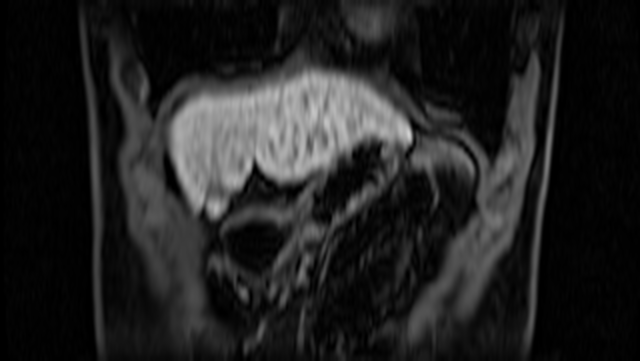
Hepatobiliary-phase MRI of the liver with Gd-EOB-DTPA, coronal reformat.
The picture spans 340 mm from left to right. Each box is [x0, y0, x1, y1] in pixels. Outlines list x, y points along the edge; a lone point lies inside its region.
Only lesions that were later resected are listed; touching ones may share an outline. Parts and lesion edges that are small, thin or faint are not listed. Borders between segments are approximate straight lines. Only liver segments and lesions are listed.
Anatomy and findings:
- Segment 2: (311, 92)
- Segment 3: (294, 143)
- Segment 4: (214, 136)